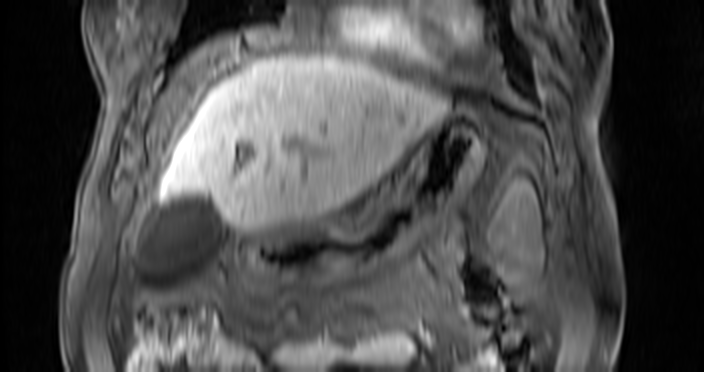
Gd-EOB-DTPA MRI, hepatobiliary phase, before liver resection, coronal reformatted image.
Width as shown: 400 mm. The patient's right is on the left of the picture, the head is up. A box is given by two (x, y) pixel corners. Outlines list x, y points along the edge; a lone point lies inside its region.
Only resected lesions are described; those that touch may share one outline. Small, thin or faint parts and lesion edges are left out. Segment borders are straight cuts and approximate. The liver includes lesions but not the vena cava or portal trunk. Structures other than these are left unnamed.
The liver is seen at (156, 52)-(447, 231). The spleen lies at (486, 180)-(547, 284).